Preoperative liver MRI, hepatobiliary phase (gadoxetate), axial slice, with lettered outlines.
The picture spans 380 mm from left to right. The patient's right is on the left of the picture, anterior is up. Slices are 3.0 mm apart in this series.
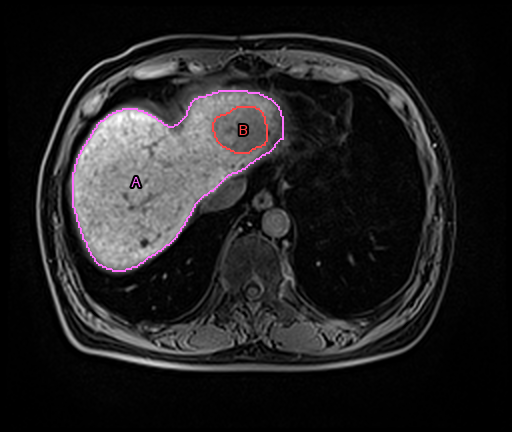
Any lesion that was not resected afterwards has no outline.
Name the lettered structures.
A: liver
B: lesion (later resected)